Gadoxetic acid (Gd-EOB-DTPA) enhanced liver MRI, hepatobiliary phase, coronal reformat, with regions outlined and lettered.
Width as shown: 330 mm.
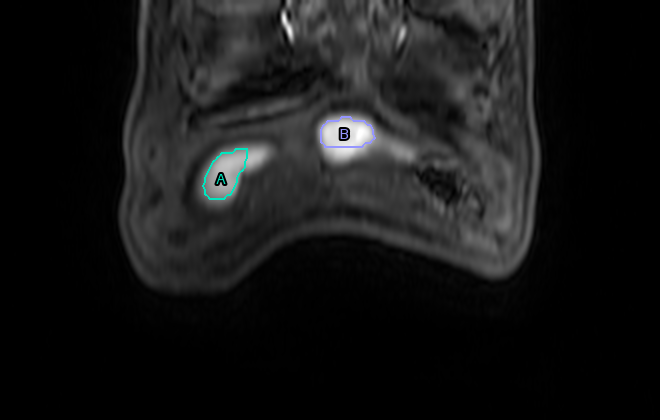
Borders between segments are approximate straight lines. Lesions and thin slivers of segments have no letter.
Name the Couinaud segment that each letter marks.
A: segment 4
B: segment 2